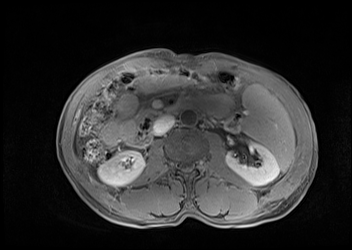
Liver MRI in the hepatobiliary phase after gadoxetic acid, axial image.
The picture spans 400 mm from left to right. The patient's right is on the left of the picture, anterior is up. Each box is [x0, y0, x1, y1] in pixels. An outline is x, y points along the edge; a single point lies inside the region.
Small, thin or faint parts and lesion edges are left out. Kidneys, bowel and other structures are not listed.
The spleen occupies [242, 84, 295, 172]. The right back muscle group (paraspinal) occupies [120, 181, 181, 217]. Left back muscle group (paraspinal): [194, 177, 254, 219].